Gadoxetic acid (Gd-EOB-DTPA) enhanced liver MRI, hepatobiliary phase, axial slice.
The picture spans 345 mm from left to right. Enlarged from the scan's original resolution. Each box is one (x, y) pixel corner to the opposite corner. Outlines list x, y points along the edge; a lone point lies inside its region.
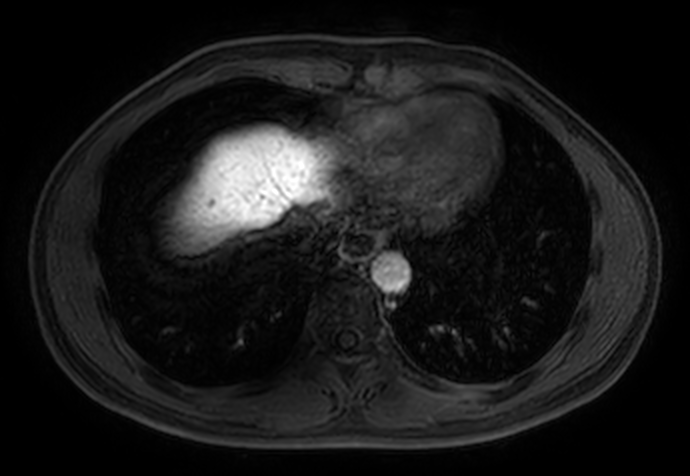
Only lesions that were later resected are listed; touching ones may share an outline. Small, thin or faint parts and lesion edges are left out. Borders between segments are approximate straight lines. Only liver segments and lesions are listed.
Anatomy and findings:
- S4: outline 258,128 277,128 317,150 321,167 319,189 313,197 286,203 222,143 230,136
- S8: outline 220,142 285,205 275,219 257,227 242,227 219,237 176,239 172,233 174,204 196,177 210,148
No lesion that was later resected is cut by this slice.